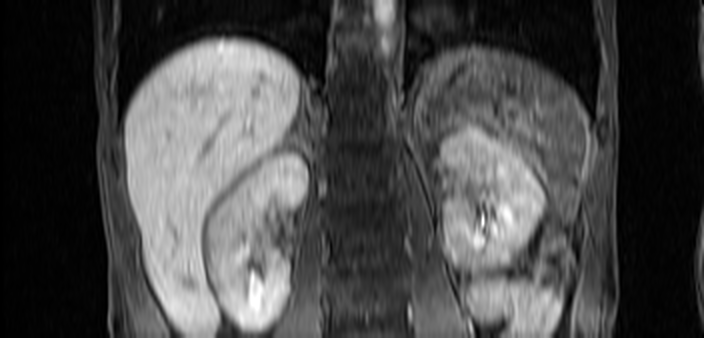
Gadoxetic acid (Gd-EOB-DTPA) enhanced liver MRI, hepatobiliary phase, coronal reconstruction from the axial series.
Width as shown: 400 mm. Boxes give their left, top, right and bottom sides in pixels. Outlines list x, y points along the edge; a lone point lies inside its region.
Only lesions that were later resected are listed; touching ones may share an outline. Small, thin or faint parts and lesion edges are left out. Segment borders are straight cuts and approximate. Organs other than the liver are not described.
Segment V occupies outline (124, 132) (177, 132) (179, 143) (189, 143) (189, 337) (182, 337) (180, 328) (166, 315) (142, 257) (140, 223) (128, 188). Segment VI lies at outline (178, 132) (283, 132) (280, 142) (263, 152) (254, 163) (247, 163) (219, 194) (211, 196) (205, 225) (199, 228) (203, 233) (201, 257) (205, 283) (219, 307) (221, 318) (215, 337) (190, 337) (190, 143) (179, 142). Segment VII: outline (197, 37) (256, 37) (259, 42) (268, 42) (271, 48) (281, 48) (295, 64) (299, 75) (291, 125) (284, 131) (192, 131) (190, 122) (182, 120) (182, 112) (194, 98) (194, 85) (188, 83) (188, 70) (196, 61). Segment VIII lies at outline (183, 42) (195, 42) (195, 61) (187, 70) (187, 83) (193, 85) (193, 98) (181, 112) (181, 120) (189, 122) (191, 131) (124, 131) (126, 107) (134, 98) (136, 85) (150, 72) (153, 63) (166, 58).
This slice passes through no resected lesion.